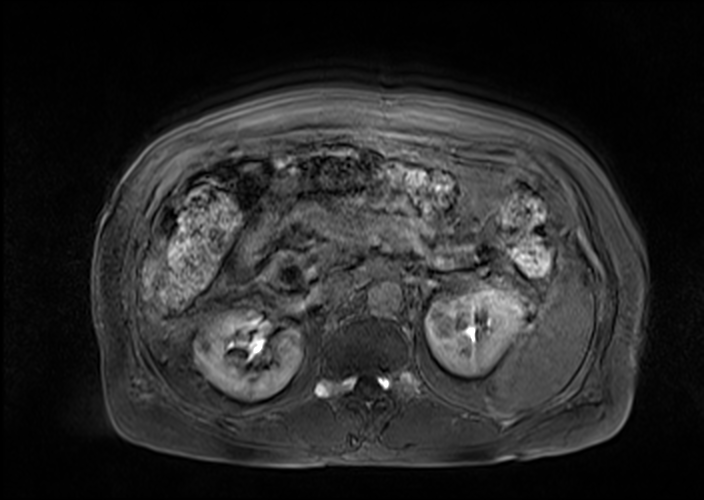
Gd-EOB-DTPA MRI, hepatobiliary phase, before liver resection, axial image.
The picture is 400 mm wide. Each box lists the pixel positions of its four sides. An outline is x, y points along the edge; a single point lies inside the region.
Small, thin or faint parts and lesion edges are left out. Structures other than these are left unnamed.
Spleen: left=498, top=288, right=587, bottom=399. The right paraspinal musculature lies at (310, 425). Left paraspinal musculature: (430, 424).